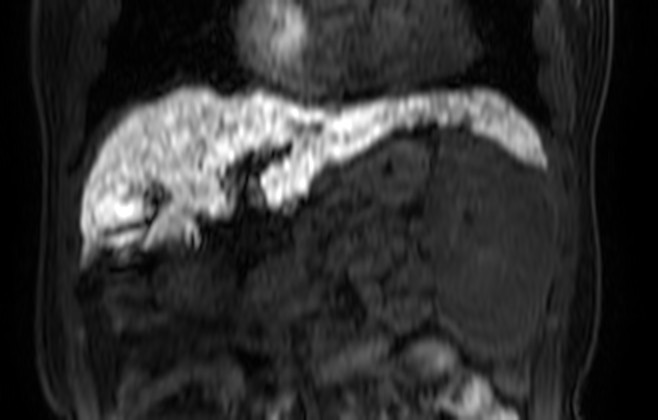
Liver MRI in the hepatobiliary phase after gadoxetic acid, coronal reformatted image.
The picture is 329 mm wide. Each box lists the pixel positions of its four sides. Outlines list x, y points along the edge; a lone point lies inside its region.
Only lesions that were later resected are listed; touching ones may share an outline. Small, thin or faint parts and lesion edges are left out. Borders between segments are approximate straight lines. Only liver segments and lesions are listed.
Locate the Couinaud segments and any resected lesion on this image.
Segment II (left lateral section, superior): outline (451, 88) (492, 88) (512, 100) (547, 162) (525, 167) (504, 143) (473, 135) (474, 127) (421, 119) (313, 171) (316, 179) (256, 179) (269, 164) (286, 162) (288, 149) (272, 147) (286, 96) (354, 104). Segment III (left lateral section, inferior) is seen at left=248, top=180, right=311, bottom=203. Segment IV (left medial section) occupies outline (206, 84) (212, 84) (225, 96) (235, 92) (276, 92) (285, 96) (279, 113) (281, 122) (271, 147) (257, 147) (235, 159) (227, 169) (233, 173) (229, 182) (217, 189) (227, 193) (234, 219) (211, 219) (206, 215). Segment V (right anterior section, inferior) occupies outline (85, 184) (133, 184) (122, 195) (97, 198) (146, 200) (155, 210) (143, 211) (125, 229) (130, 243) (111, 243) (84, 266) (78, 261) (86, 242) (82, 221) (90, 218) (82, 206) and box left=162, top=184, right=205, bottom=215. Segment VIII (right anterior section, superior) lies at left=86, top=84, right=205, bottom=183.
No lesion that was later resected is cut by this slice.